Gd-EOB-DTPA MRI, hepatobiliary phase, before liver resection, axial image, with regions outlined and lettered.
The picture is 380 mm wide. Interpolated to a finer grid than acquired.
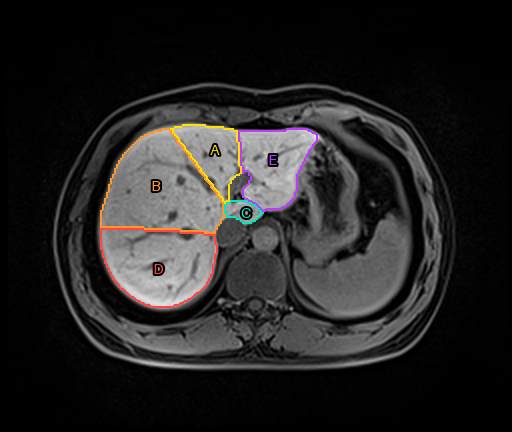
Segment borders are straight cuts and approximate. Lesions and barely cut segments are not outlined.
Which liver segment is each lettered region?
A: segment 4
B: segment 8
C: segment 1
D: segment 7
E: segment 3